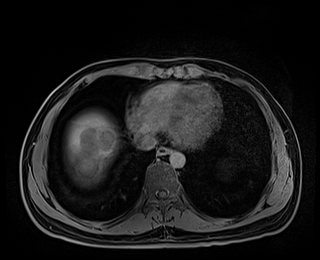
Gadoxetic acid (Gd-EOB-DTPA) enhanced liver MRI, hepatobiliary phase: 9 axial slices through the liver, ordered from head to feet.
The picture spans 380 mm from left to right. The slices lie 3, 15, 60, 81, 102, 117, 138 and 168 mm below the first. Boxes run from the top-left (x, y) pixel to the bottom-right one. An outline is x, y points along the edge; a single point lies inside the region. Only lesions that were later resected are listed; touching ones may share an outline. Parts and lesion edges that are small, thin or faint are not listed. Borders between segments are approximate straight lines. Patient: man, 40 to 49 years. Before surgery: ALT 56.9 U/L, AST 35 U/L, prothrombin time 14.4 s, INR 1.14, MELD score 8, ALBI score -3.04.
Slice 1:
Cuts segments IV, VII and VIII. Hepatic lesion at (67, 127) to (115, 179), lying in segment VIII, partly also segment VII, measuring 67 mm on this slice, hypointense relative to the liver.
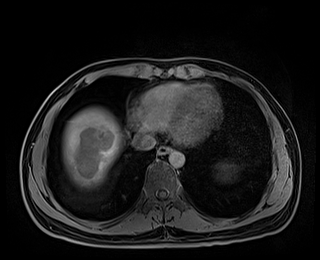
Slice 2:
Cuts segments IV, VII and VIII. Hepatic lesion at (74, 127) to (114, 178), lying in segment VIII with extension into segment VII, longest diameter 66 mm here, hypointense relative to the liver.
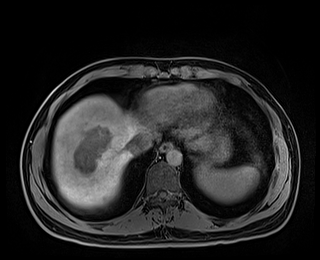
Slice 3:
Cuts segments IV, VII and VIII. Hepatic lesion at (73, 125) to (112, 176), lying in segment VIII, partly also segment VII, measuring 64 mm on this slice, hypointense relative to the liver.
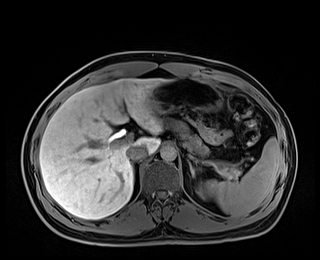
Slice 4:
Cuts segments I, III, IV, VII and VIII.
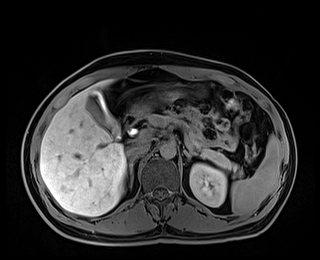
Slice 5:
Cuts segments IV, V and VI.
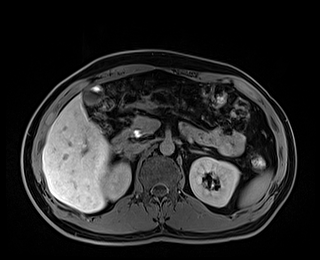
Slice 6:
Cuts segments V and VI.
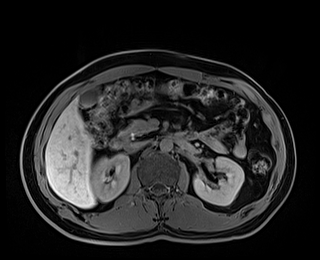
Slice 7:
Cuts segments V and VI.
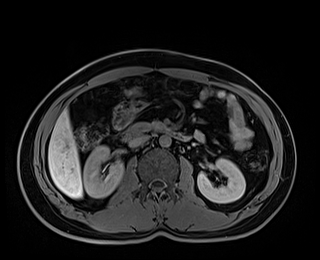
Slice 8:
Cuts segments V and VI.
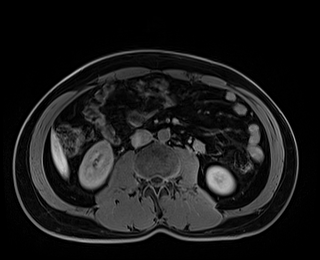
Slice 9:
Cuts the liver.
Impression: hepatic lesion in segment VIII, extending into segment VII, up to 68 mm across; later resected. Pathology after resection: hepatocellular carcinoma. Non-tumoral liver on pathology: fibrosis or cirrhosis.
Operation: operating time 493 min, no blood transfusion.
Outcome: no grade B/C post-hepatectomy liver failure.